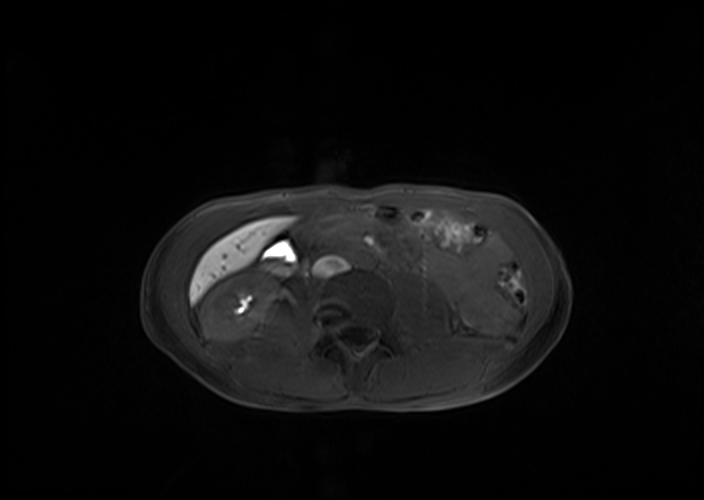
Liver MRI in the hepatobiliary phase after gadoxetic acid, transverse slice.
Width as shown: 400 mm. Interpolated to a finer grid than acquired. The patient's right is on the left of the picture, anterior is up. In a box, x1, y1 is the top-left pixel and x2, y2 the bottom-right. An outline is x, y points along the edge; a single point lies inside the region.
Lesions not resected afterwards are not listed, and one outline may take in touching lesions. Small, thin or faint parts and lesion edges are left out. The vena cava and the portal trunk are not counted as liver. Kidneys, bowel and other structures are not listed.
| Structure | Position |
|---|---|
| liver | outline 288,216 295,216 295,221 286,225 265,246 263,253 255,261 218,277 199,303 193,307 190,305 190,280 206,252 230,232 242,226 |
| right back muscle group (paraspinal) | (287, 374) |
| left back muscle group (paraspinal) | (427, 372) |